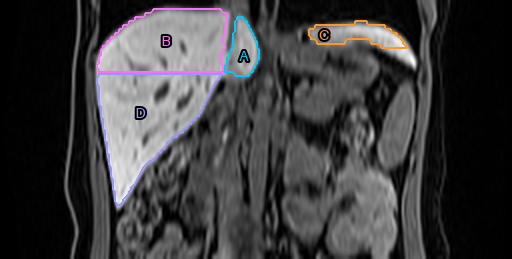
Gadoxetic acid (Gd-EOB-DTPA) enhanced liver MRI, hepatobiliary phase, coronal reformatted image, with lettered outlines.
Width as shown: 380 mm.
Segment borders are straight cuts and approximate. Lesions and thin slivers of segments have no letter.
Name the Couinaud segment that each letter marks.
A: segment I
B: segment VIII
C: segment II
D: segment V